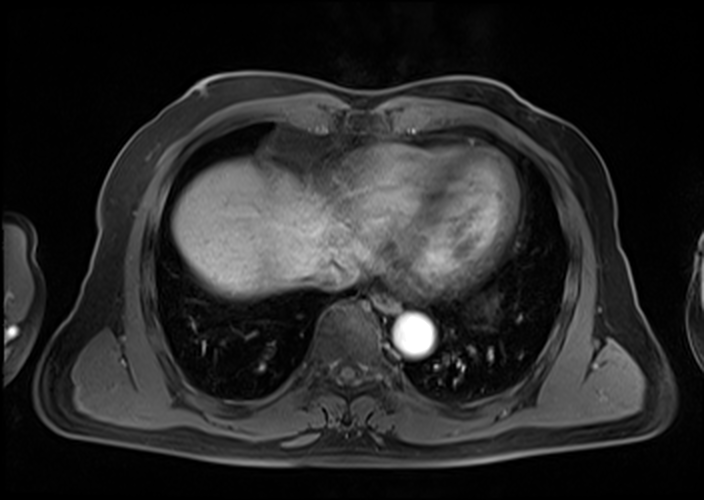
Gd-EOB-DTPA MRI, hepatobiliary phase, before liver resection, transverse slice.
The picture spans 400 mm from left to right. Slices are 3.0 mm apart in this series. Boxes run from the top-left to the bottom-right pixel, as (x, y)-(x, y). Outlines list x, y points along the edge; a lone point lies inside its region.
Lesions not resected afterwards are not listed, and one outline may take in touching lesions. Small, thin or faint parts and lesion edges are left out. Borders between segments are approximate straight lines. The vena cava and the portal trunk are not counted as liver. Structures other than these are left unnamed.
The liver lies at (172, 160)-(321, 295).